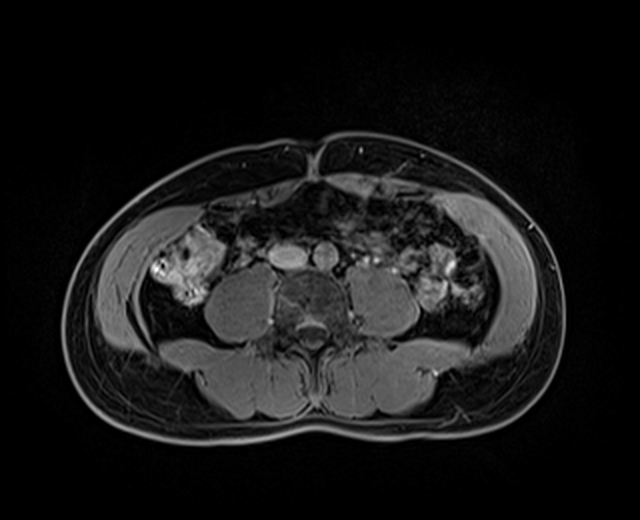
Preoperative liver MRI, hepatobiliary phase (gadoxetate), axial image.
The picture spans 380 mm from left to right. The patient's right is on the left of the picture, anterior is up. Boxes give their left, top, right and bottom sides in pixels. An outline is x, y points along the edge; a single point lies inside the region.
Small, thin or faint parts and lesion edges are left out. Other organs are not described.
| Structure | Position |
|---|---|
| right paraspinal muscle group | left=202, top=356, right=305, bottom=415 |
| left paraspinal muscle group | left=322, top=350, right=429, bottom=415 |